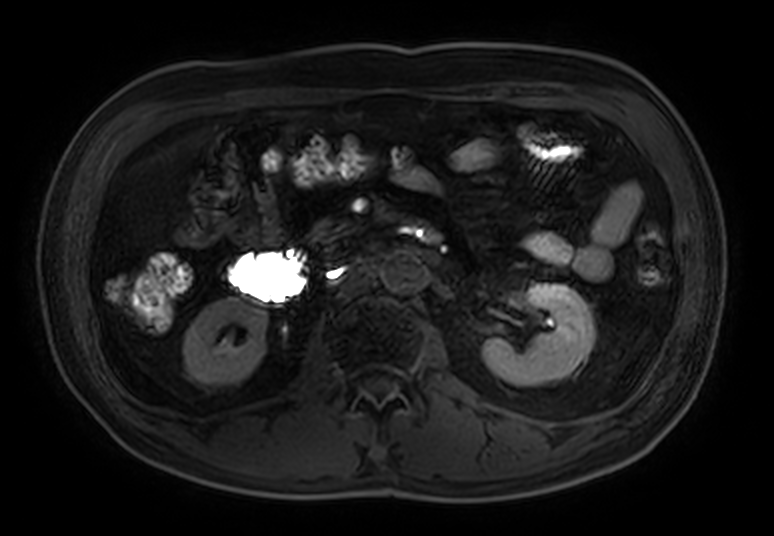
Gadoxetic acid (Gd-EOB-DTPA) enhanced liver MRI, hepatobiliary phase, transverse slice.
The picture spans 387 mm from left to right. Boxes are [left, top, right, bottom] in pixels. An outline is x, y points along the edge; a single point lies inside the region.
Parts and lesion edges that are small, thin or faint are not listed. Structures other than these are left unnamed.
Right paraspinal muscle group (erector spinae): outline 314,402 326,406 339,402 354,412 371,416 373,437 357,450 359,463 353,471 317,477 280,475 224,463 210,453 212,436 232,422 244,418 271,420. The left paraspinal muscle group (erector spinae) lies at outline 430,390 437,390 476,412 543,430 549,444 547,457 521,471 475,477 408,473 388,437 388,422 396,410 417,414 429,406.